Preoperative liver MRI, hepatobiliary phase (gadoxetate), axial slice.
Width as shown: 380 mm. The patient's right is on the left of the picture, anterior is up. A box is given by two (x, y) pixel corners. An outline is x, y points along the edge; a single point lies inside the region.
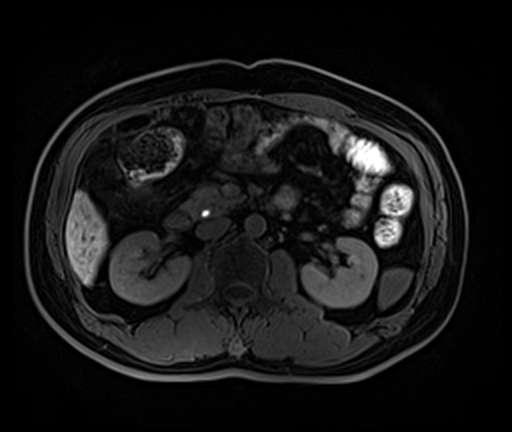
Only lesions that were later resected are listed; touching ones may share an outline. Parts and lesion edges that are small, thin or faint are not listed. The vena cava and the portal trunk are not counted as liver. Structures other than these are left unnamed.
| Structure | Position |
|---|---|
| liver | outline (76, 192) (87, 196) (101, 218) (105, 230) (105, 247) (89, 283) (84, 283) (72, 267) (66, 245) (66, 222) |
| spleen | outline (388, 270) (407, 270) (411, 274) (411, 281) (387, 307) (384, 307) (380, 303) (380, 288) (382, 278) |
| right paraspinal muscle group (erector spinae) | outline (202, 308) (213, 308) (217, 315) (223, 316) (231, 326) (231, 337) (221, 338) (219, 353) (202, 355) (195, 359) (156, 359) (138, 347) (136, 330) (148, 320) (167, 318) (172, 324) (177, 324) (190, 310) |
| left paraspinal muscle group (erector spinae) | outline (286, 300) (293, 300) (308, 314) (332, 326) (345, 328) (349, 332) (349, 347) (335, 361) (294, 361) (293, 355) (260, 357) (254, 353) (254, 340) (244, 335) (244, 322) (261, 318) (268, 308) (281, 308) |